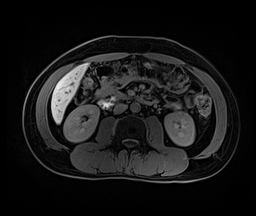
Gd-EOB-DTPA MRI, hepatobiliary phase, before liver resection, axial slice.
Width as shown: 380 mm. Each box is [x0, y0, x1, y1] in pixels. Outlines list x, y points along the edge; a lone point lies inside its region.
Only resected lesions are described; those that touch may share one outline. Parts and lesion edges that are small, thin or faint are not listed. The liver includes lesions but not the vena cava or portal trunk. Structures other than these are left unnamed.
Located structures:
- Liver: outline 82,64 86,64 86,68 79,80 78,85 73,95 68,101 63,111 60,122 57,123 53,117 51,108 51,102 55,87 66,74
- Right paraspinal musculature: [70, 151, 124, 172]
- Left paraspinal musculature: [131, 151, 187, 175]
No resected lesion lies on this slice.